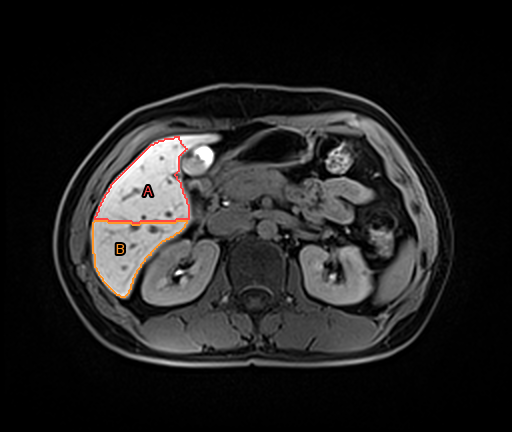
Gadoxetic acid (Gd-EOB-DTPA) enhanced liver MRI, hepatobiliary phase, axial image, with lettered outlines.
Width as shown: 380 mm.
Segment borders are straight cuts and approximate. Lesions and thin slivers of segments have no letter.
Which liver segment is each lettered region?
A: segment 5
B: segment 6